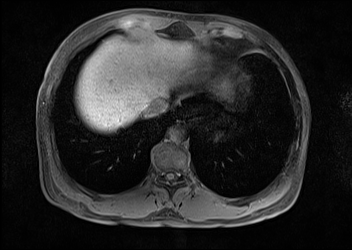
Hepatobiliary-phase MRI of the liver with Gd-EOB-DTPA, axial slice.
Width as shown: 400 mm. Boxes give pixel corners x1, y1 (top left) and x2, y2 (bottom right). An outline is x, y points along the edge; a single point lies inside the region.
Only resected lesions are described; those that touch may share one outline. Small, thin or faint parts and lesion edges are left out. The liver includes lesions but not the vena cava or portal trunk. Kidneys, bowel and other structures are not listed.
The liver occupies x1=77 y1=36 x2=194 y2=130.
No lesion that was later resected is cut by this slice.